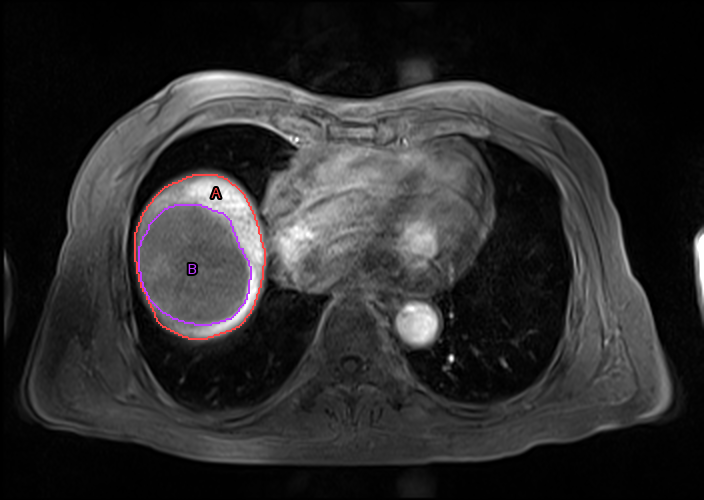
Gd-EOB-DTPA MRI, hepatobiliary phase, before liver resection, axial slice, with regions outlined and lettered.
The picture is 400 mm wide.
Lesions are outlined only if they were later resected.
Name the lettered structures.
A: liver
B: liver lesion (later resected)